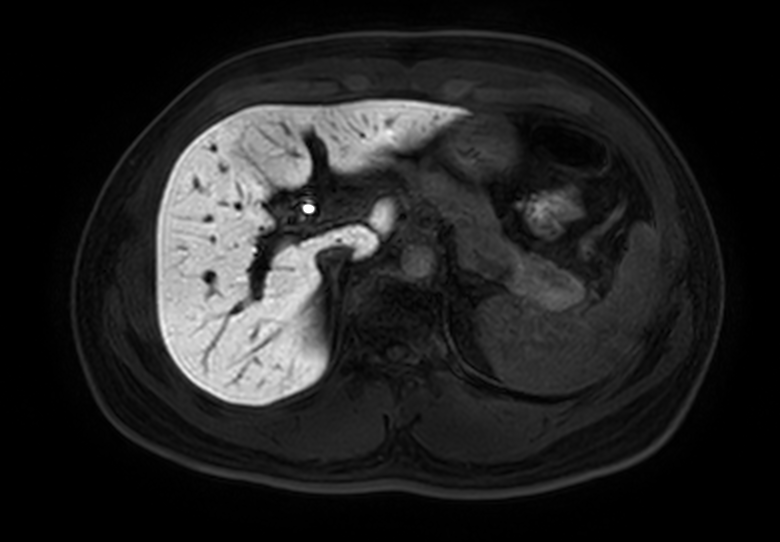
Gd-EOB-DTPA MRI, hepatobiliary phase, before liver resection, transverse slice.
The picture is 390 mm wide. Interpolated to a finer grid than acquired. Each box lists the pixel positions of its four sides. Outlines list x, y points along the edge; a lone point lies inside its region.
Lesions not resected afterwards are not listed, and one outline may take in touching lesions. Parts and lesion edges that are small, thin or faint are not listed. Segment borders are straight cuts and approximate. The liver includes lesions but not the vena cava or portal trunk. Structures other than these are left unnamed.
Liver: outline (368, 100) (467, 117) (341, 175) (315, 127) (295, 132) (311, 169) (295, 189) (265, 188) (259, 209) (273, 225) (253, 246) (250, 278) (304, 236) (365, 228) (382, 200) (393, 227) (355, 263) (343, 245) (317, 252) (327, 363) (309, 381) (263, 407) (212, 399) (164, 351) (154, 305) (156, 220) (178, 154) (252, 106) (317, 112). The spleen is seen at outline (638, 224) (651, 230) (657, 244) (659, 289) (627, 351) (603, 375) (561, 393) (528, 393) (504, 381) (480, 345) (480, 316) (490, 304) (503, 300) (540, 316) (581, 316) (610, 293) (628, 251) (630, 232).
This slice passes through no resected lesion.